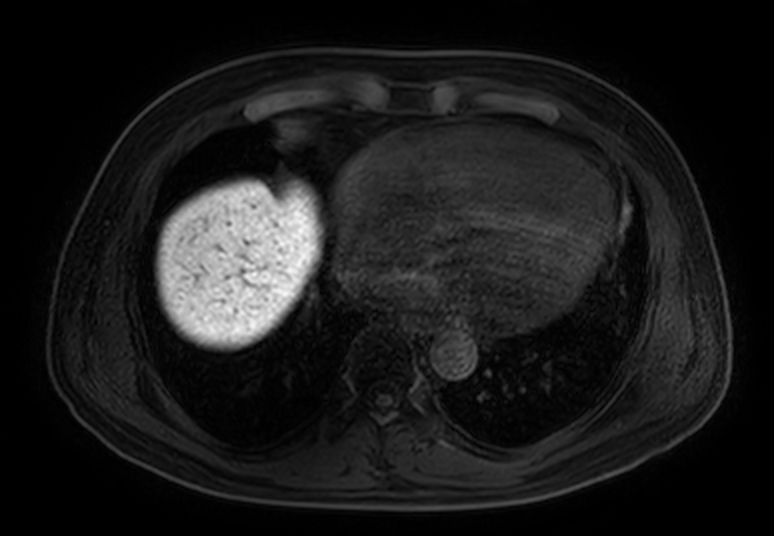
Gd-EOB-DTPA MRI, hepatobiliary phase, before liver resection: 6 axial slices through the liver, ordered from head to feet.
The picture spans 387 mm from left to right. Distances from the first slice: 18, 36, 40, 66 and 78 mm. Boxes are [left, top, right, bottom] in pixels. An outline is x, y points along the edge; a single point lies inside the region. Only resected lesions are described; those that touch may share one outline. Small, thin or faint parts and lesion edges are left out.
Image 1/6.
Cuts the liver.
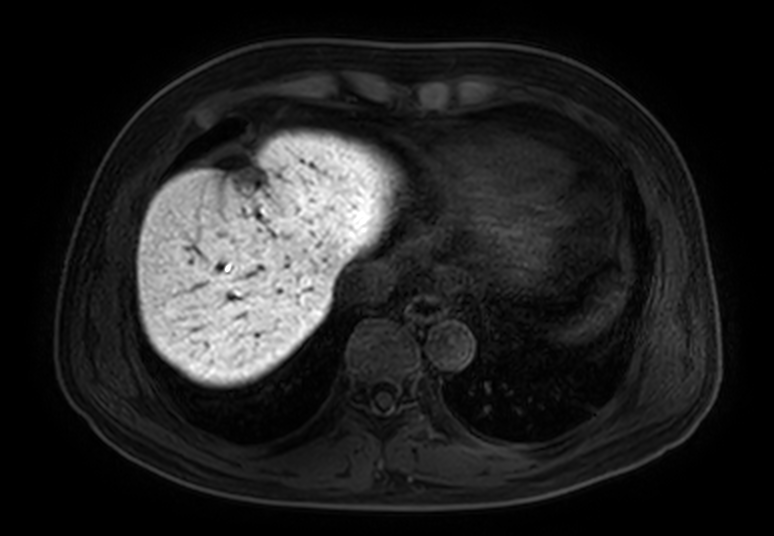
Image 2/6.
Cuts the liver.
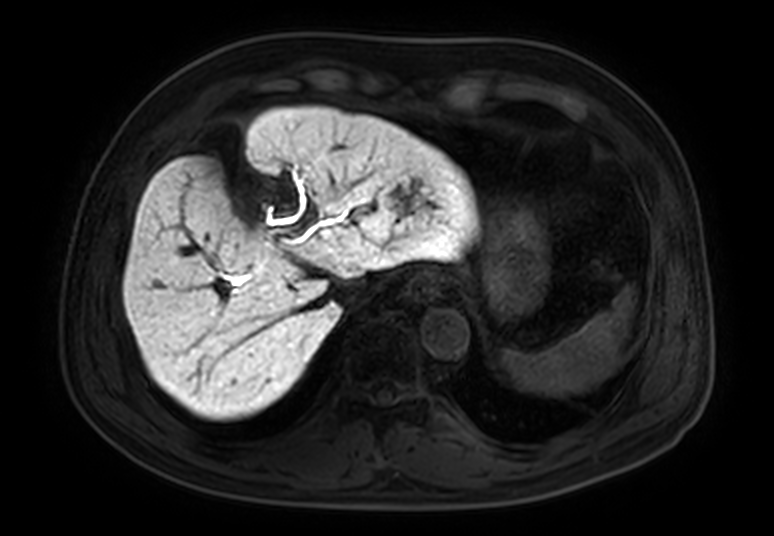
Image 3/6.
Cuts the liver. Lesion at [382, 174, 441, 225], longest diameter 31 mm here, darker than the surrounding parenchyma.
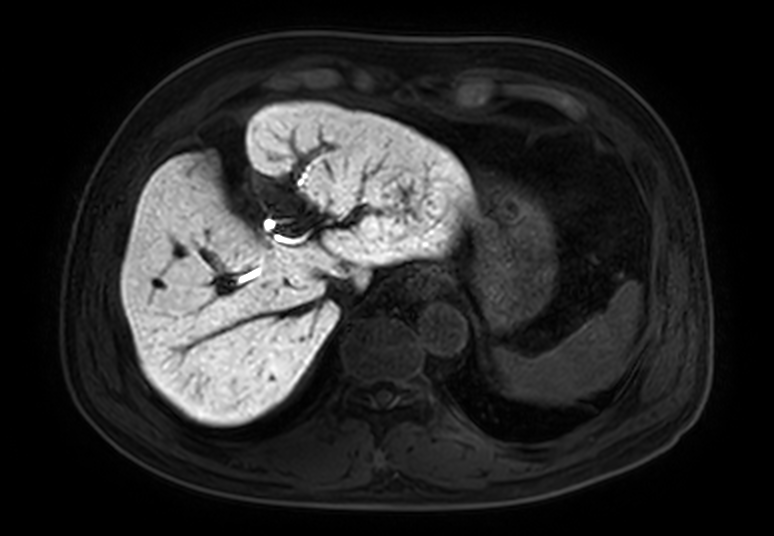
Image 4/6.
Cuts the liver. Lesion at [376, 170, 447, 239], measuring 39 mm on this slice.
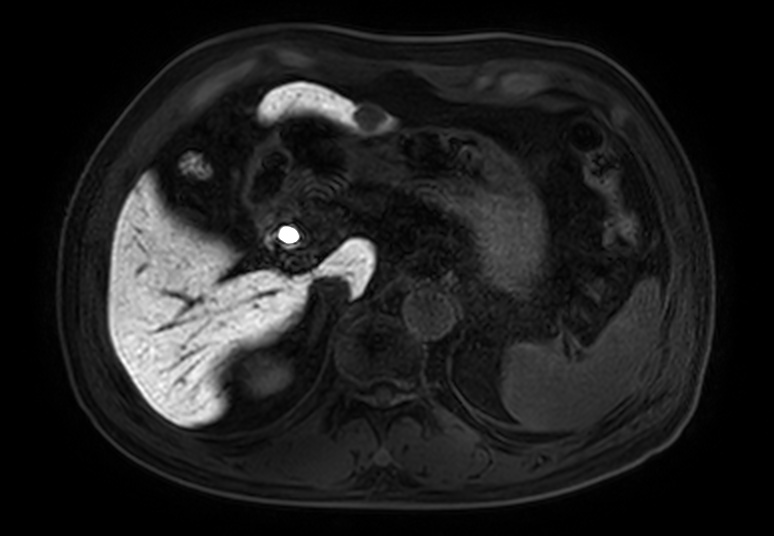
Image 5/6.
Cuts the liver.
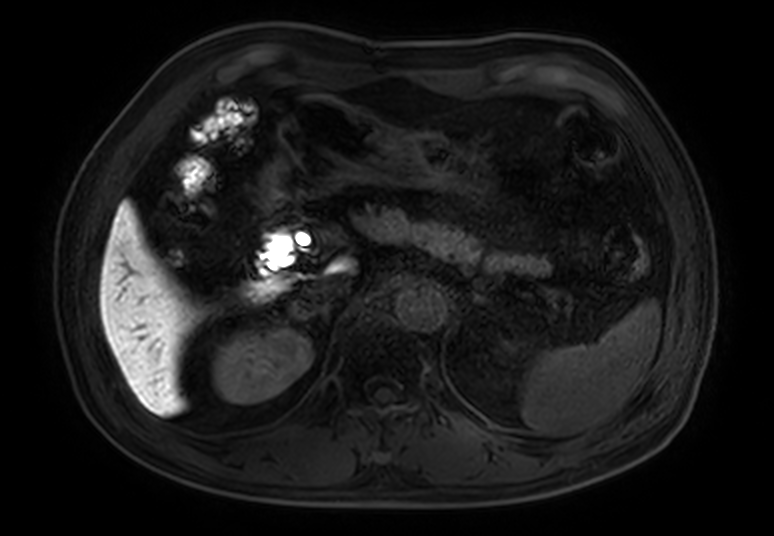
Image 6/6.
Cuts the liver.
Impression: lesion, up to 40 mm across; later resected. Pathology after resection: hepatocellular carcinoma with intrahepatic cholangiocarcinoma. Pathology of the surrounding liver: hepatitis.